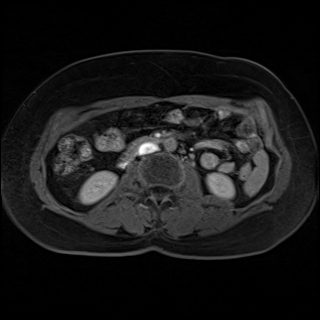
Preoperative liver MRI, hepatobiliary phase (gadoxetate), axial image.
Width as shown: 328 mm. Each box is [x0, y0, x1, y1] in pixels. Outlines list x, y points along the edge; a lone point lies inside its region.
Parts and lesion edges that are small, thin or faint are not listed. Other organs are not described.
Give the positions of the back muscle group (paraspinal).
The right back muscle group (paraspinal) is seen at outline 121,201 130,202 134,206 141,204 145,207 149,214 149,221 147,226 142,227 141,233 130,232 122,224 116,226 114,231 106,231 88,222 87,216 90,213 115,205. Left back muscle group (paraspinal): outline 180,205 191,205 202,209 210,207 214,209 228,208 231,211 231,219 226,225 217,230 202,233 199,230 193,229 188,234 173,236 163,227 161,214 172,207 179,208.